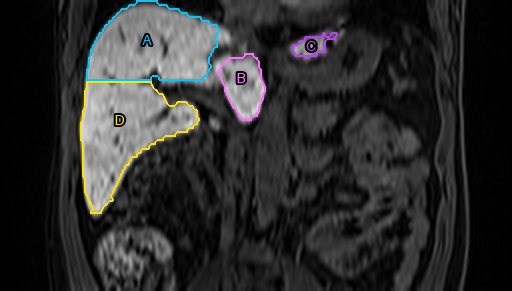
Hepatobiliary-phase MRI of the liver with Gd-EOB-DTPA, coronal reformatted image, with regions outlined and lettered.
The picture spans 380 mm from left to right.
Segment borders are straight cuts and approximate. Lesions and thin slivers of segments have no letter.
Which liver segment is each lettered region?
A: segment VIII
B: segment I
C: segment II
D: segment V